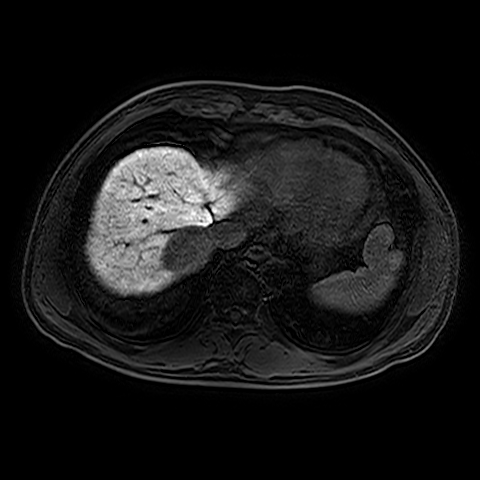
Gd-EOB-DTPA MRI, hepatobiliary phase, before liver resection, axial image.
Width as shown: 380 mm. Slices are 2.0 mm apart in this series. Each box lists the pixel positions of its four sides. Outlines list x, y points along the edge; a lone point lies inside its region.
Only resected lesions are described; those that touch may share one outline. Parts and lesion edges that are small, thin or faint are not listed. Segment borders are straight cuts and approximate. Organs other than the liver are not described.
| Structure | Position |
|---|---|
| segment II | outline (205, 168) (217, 173) (221, 186) (228, 186) (233, 192) (233, 202) (228, 210) (223, 213) (220, 214) (212, 210) |
| segment IV | outline (160, 147) (182, 150) (205, 169) (210, 201) (206, 201) (203, 206) (208, 211) (210, 220) (127, 157) (141, 150) |
| segment VII | outline (199, 230) (204, 230) (211, 240) (209, 259) (206, 264) (170, 278) (153, 290) (121, 293) (102, 281) (90, 259) (89, 251) |
| segment VIII | outline (125, 158) (203, 214) (209, 222) (201, 226) (203, 229) (88, 250) (88, 235) (100, 192) (111, 171) |
| liver lesion | outline (185, 229) (203, 231) (209, 243) (209, 259) (204, 266) (183, 274) (171, 274) (161, 262) (160, 256) (169, 240); lying in segment VII; 43 mm across on this slice; darker than the surrounding parenchyma |